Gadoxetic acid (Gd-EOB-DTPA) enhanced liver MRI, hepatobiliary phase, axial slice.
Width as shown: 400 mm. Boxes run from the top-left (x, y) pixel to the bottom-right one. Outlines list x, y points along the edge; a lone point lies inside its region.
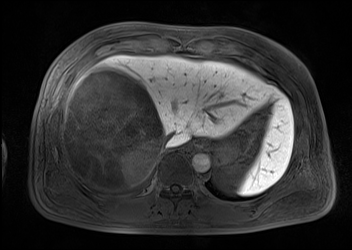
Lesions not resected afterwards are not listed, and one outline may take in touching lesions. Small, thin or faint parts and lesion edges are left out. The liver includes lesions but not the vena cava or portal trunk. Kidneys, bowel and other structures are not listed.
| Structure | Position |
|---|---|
| liver | outline 117,54 221,61 255,74 266,84 275,85 288,98 293,117 293,144 283,174 264,191 248,196 237,193 267,130 273,107 268,97 224,136 192,134 185,143 166,147 176,131 168,134 154,168 136,187 103,193 86,186 69,166 62,149 66,103 74,83 87,69 |
| spleen | outline 220,173 222,174 223,173 224,174 231,174 231,176 233,178 236,177 237,185 235,184 228,184 227,185 220,184 218,178 218,174 |
| liver lesion | outline 103,67 122,71 139,79 146,86 157,106 165,135 164,143 143,179 132,186 117,191 84,180 72,167 64,143 64,121 69,98 79,83 92,70; longest diameter 143 mm here; hypointense to the surrounding liver |